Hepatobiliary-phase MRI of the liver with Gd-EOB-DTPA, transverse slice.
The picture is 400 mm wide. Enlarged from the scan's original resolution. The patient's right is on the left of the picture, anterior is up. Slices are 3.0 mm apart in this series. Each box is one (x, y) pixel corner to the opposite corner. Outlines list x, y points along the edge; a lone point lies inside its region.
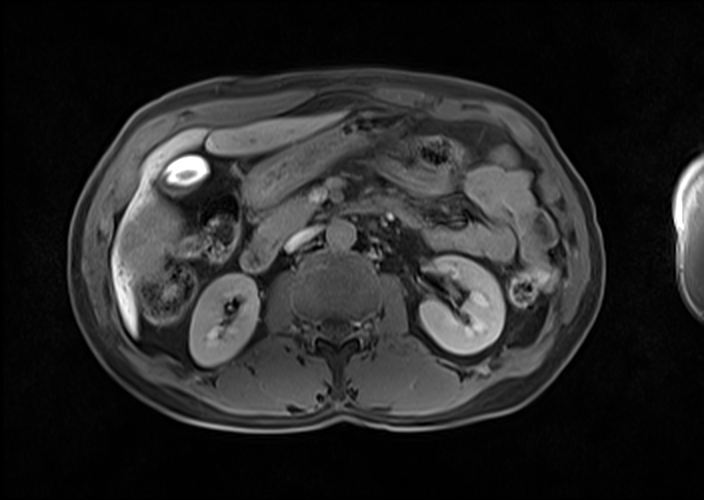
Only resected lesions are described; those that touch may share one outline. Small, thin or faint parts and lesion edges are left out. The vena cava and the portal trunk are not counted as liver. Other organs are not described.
Located structures:
- Liver: outline 190,128 207,130 201,145 170,157 165,162 167,167 153,180 153,191 175,212 183,227 169,238 163,267 153,275 142,275 133,284 139,327 130,333 120,317 112,273 112,250 120,222 138,189 144,160 150,152 161,150 160,144 163,146 and outline 330,112 347,113 325,127 257,155 218,155 206,151 206,142 214,130 239,128 258,120
- Right paraspinal muscle group: outline 276,350 293,350 298,362 319,360 325,366 327,383 323,393 315,396 313,405 307,409 284,405 281,411 244,411 216,397 212,388 218,374
- Left paraspinal muscle group: outline 380,344 389,344 453,372 457,393 433,409 413,413 390,413 387,409 358,405 354,401 358,392 348,389 344,366 356,356 373,356
- Hepatic lesion: outline 158,200 173,212 183,227 165,240 163,267 153,275 138,275 122,261 120,238 132,214 146,202; 44 mm across on this slice; hypointense relative to the liver